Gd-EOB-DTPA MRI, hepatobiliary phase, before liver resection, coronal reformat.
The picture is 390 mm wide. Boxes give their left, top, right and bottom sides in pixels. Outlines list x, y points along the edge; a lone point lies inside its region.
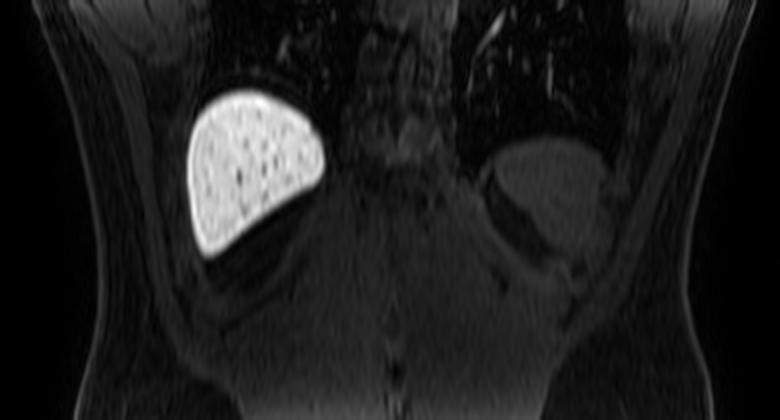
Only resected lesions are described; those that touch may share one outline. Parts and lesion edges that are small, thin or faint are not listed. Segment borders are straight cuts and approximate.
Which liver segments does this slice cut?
Segments 6 and 7.
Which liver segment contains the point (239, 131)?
Segment 7.
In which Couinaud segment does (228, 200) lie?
Segment 6.
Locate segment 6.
left=182, top=168, right=327, bottom=255.